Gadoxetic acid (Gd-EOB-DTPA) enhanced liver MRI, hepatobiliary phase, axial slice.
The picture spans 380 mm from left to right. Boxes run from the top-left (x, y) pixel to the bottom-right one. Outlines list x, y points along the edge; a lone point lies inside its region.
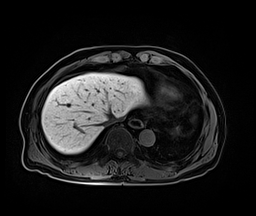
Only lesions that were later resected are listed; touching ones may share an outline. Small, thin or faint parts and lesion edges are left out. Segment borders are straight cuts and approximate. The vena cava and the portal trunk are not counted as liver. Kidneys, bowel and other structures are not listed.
The liver is seen at outline 87,73 111,73 128,77 134,77 138,79 141,83 148,101 145,104 132,107 121,116 115,116 111,112 107,113 105,115 106,119 99,124 102,126 102,129 86,148 74,153 65,153 56,149 49,142 44,132 42,125 43,107 47,97 55,87 67,80.